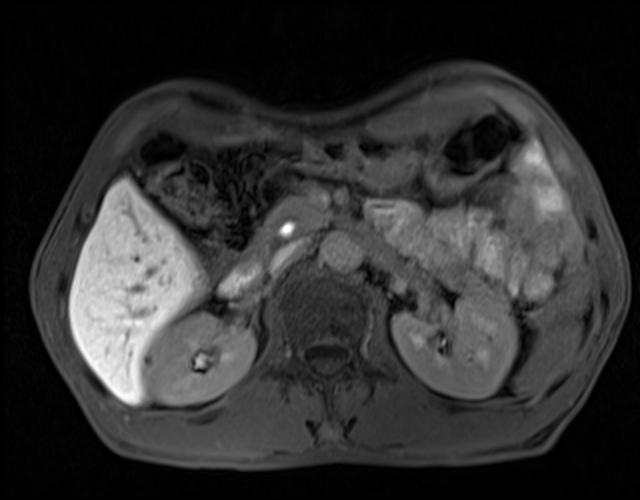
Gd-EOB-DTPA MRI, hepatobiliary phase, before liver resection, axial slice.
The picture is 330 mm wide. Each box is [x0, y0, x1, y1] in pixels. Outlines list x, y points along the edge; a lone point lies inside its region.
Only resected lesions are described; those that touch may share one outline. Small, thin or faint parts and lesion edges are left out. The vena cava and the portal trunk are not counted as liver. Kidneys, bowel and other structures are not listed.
The liver occupies outline 122,176 127,176 173,224 205,270 205,293 201,299 162,327 149,342 141,362 141,383 145,389 137,403 124,403 104,385 86,363 70,333 70,290 76,266 104,196. The spleen is seen at outline 556,316 567,316 579,324 581,337 571,357 549,383 529,393 520,393 514,387 516,376 526,369 542,332. The right back muscle group (paraspinal) lies at (261, 421). The left back muscle group (paraspinal) lies at (395, 413).